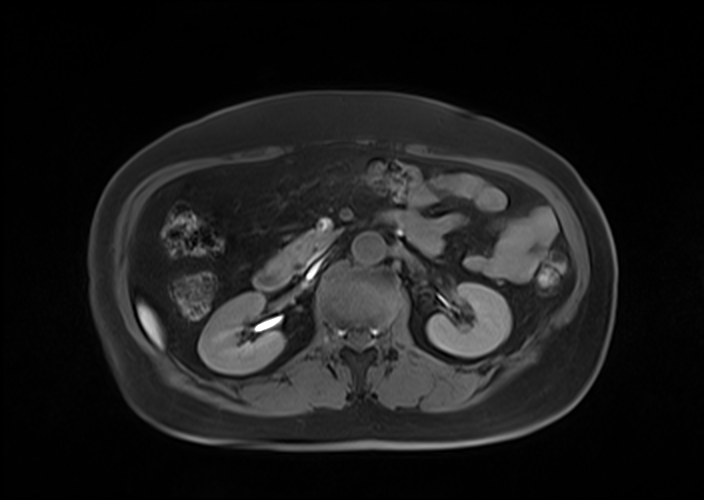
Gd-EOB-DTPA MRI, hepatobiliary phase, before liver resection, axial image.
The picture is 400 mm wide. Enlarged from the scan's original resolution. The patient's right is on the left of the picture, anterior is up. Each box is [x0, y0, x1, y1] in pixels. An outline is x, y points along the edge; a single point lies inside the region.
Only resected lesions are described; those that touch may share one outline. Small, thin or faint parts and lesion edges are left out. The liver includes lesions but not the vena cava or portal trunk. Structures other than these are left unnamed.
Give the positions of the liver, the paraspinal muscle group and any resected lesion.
Liver: outline 140,308 147,308 151,312 153,321 157,326 157,331 159,332 159,343 154,341 150,337 150,334 146,331 146,328 140,319. The right paraspinal muscle group lies at [238, 360, 349, 415]. The left paraspinal muscle group is seen at [368, 356, 481, 411].
No resected lesion lies on this slice.